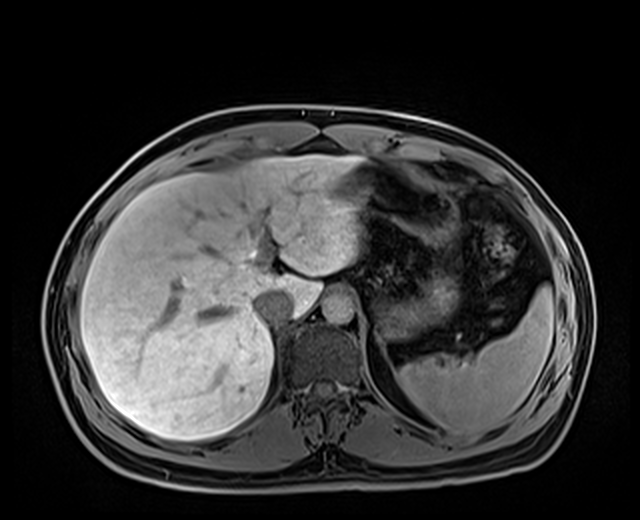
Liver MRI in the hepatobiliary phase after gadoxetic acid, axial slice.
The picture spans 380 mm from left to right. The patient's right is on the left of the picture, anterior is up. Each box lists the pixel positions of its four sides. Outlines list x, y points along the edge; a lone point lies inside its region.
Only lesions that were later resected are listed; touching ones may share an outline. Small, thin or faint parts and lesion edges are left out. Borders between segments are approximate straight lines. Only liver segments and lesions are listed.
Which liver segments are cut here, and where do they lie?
Segment 1 occupies outline (282, 272) (295, 272) (321, 282) (321, 291) (317, 299) (299, 317) (294, 317) (294, 302) (285, 291) (264, 291) (262, 287) (262, 278) (266, 274). Segment 2 occupies outline (310, 154) (363, 158) (350, 167) (335, 186) (335, 195) (353, 212) (355, 253) (339, 269) (315, 277) (298, 273) (280, 259) (280, 244) (274, 237) (268, 190) (260, 165) (262, 158) (295, 158). Segment 4 occupies outline (252, 160) (259, 160) (261, 166) (273, 224) (273, 235) (268, 231) (263, 236) (255, 254) (255, 265) (265, 274) (263, 277) (230, 261) (138, 197) (146, 188) (182, 174) (221, 172). Segment 7 is seen at outline (232, 310) (255, 312) (269, 334) (273, 361) (261, 403) (231, 429) (199, 439) (162, 437) (124, 415) (104, 395) (82, 336). Segment 8 occupies outline (134, 198) (139, 198) (230, 262) (261, 278) (263, 291) (253, 300) (251, 309) (232, 309) (82, 335) (80, 310) (88, 270) (112, 222).
This slice passes through no resected lesion.